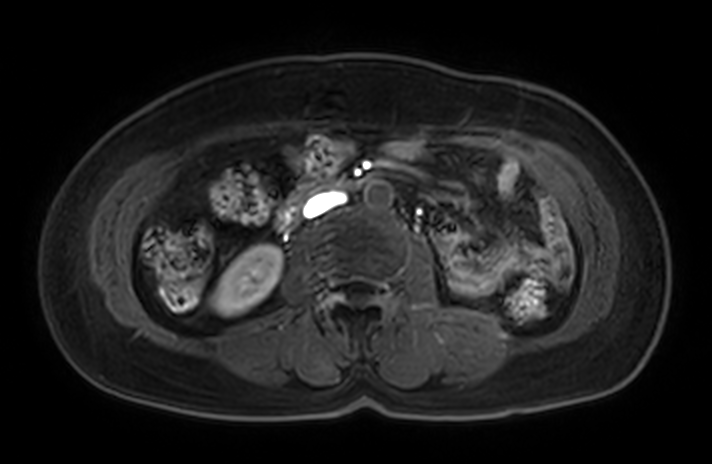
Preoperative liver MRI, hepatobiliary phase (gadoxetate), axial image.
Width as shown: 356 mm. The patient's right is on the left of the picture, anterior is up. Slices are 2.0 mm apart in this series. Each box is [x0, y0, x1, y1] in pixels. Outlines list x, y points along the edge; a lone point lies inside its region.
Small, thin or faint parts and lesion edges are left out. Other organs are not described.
{"right paraspinal muscle group": "[214, 310, 351, 385]", "left paraspinal muscle group": "[378, 314, 507, 387]"}